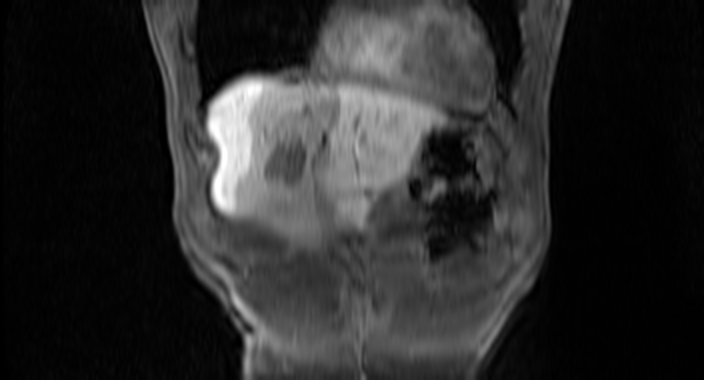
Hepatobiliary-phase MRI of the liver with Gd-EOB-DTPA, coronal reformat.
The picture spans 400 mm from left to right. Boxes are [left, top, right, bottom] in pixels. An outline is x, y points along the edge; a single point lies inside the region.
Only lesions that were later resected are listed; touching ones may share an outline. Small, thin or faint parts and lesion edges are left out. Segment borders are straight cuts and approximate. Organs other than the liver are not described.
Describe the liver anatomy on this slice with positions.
Segment 2: outline 343,84 356,84 359,90 396,90 399,95 428,100 431,106 445,106 443,120 435,122 424,142 321,142 324,122 328,120 328,112 334,109 332,101 336,90. Segment 3 lies at outline 319,142 423,143 423,146 413,164 413,172 405,180 404,189 383,189 366,221 343,221 320,199 318,186 310,175 300,172 312,162. Segment 4 is seen at outline 268,79 330,84 335,90 317,151 299,170 313,180 327,207 305,217 316,226 229,221 216,204 212,175 218,172 220,154 234,141 232,133 250,106 266,93. Segment 8: outline 247,74 267,75 265,93 259,94 249,106 245,120 237,122 237,130 231,133 233,141 227,141 225,147 215,147 206,130 210,101 222,93 225,84 233,84 235,79 244,79. Liver lesion: outline 271,132 302,132 309,143 309,156 315,162 313,172 302,184 264,183 264,164 272,146, lying in segment 4, 36 mm across on this slice, darker than the surrounding parenchyma.